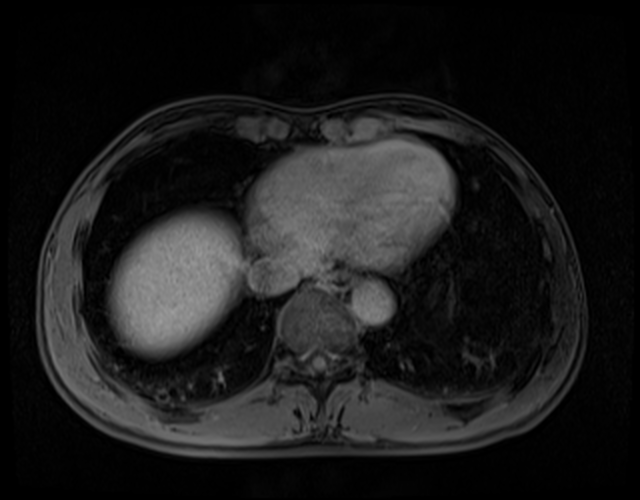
Gd-EOB-DTPA MRI, hepatobiliary phase, before liver resection, axial slice.
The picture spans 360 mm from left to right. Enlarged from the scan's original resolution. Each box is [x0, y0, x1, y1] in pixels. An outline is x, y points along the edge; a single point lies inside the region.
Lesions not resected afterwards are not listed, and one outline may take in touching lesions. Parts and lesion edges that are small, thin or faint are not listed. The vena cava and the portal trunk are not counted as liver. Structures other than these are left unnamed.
The liver is seen at [116, 216, 237, 345].
No lesion that was later resected is cut by this slice.